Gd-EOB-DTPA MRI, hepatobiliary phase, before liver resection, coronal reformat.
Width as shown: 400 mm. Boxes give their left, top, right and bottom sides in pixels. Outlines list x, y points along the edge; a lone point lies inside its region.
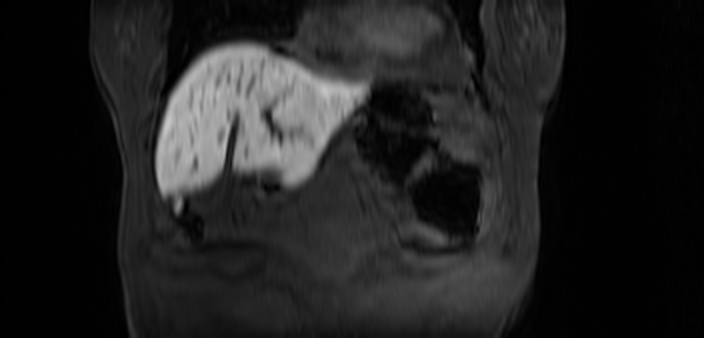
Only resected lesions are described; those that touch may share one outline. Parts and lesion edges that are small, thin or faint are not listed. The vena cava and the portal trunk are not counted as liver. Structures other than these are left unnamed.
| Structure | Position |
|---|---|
| liver | left=154, top=48, right=365, bottom=194 |